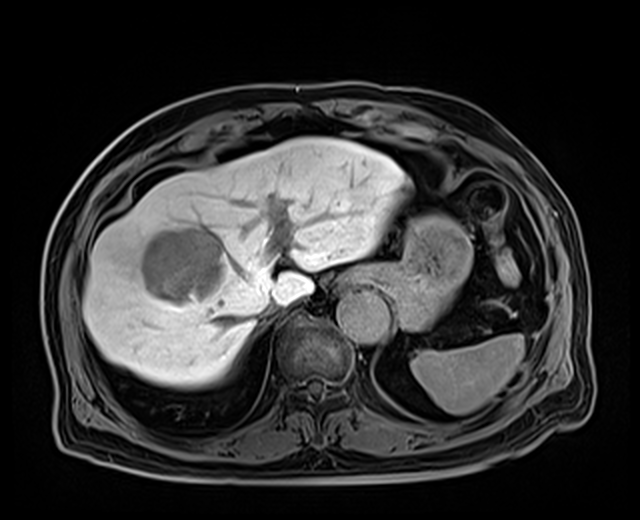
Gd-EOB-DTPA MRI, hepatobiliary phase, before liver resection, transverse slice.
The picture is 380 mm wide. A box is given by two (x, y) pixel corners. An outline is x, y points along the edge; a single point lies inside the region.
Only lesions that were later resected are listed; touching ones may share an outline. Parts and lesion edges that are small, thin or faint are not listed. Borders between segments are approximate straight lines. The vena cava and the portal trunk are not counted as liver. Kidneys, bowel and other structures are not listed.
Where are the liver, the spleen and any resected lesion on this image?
The liver occupies (82, 136)-(413, 391). The spleen lies at (412, 334)-(523, 411). The lesion is seen at (142, 226)-(227, 307), located in segment VIII, measuring 54 mm on this slice, hypointense relative to the liver.